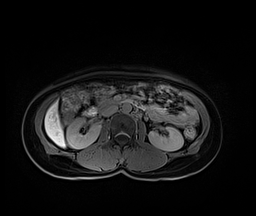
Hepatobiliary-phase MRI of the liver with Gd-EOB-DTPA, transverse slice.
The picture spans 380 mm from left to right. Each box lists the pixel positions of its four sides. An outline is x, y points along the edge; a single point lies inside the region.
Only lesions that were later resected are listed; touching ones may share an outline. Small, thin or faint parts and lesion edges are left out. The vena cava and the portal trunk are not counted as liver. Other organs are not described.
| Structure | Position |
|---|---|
| liver | left=45, top=102, right=64, bottom=146 |
| right back muscle group (paraspinal) | left=77, top=149, right=119, bottom=170 |
| left back muscle group (paraspinal) | left=124, top=149, right=167, bottom=170 |